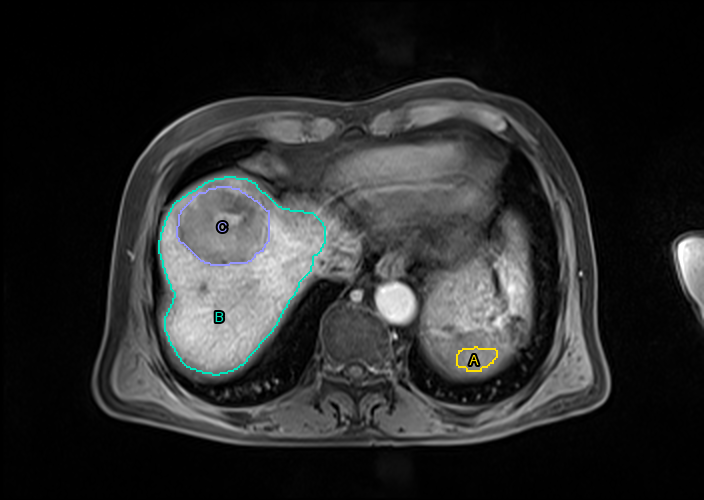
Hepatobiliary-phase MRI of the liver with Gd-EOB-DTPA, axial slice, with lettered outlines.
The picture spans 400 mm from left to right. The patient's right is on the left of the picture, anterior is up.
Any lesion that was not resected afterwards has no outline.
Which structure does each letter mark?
A: spleen
B: liver
C: focal liver lesion (later resected)